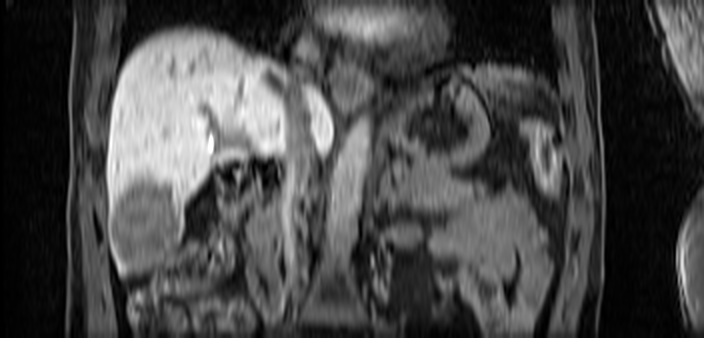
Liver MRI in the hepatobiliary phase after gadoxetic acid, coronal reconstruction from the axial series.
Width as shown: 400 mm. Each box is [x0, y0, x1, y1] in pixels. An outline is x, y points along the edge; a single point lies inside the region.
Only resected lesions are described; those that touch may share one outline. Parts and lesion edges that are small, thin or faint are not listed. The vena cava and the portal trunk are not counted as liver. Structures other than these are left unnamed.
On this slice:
- Liver: outline 169,26 210,26 285,75 289,133 285,151 289,157 274,157 272,152 223,157 195,194 187,196 183,236 175,252 165,254 167,262 158,268 135,268 121,279 108,236 110,112 128,54 143,37 166,32 and outline 304,85 317,85 333,117 333,141 325,157 318,157 316,143 312,141 308,101 300,93
- Hepatic lesion: outline 134,180 153,180 161,190 166,190 175,207 175,215 179,217 175,239 179,246 175,252 165,252 156,268 125,268 124,260 112,246 114,239 110,228 114,207 118,196 123,195; measuring 53 mm on this slice; hypointense to the surrounding liver